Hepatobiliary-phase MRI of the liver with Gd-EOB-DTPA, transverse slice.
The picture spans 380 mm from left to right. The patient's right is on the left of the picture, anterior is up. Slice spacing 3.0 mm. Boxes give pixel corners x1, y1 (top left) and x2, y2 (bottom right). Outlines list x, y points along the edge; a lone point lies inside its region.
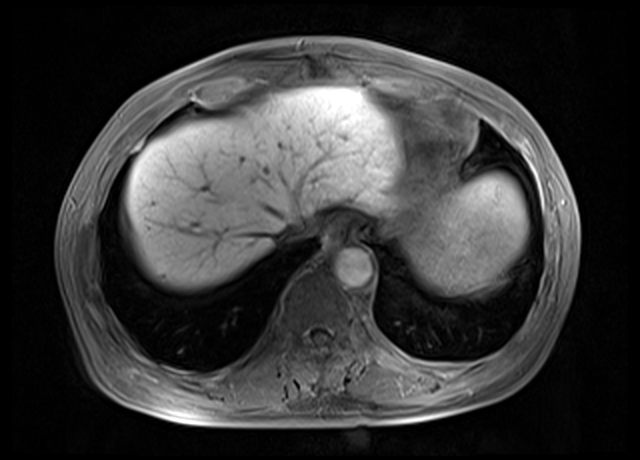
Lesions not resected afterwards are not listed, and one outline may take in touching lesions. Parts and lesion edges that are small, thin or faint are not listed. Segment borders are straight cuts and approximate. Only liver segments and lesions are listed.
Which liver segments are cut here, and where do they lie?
Segment II: outline 304,88 359,90 389,120 401,158 391,186 395,198 393,209 368,211 353,199 328,201 317,207 311,203 300,205 270,96. Segment IV is seen at outline 268,98 271,98 299,202 299,207 289,217 256,199 168,135 190,122 239,116. Segment VII is seen at outline 200,234 267,234 271,245 265,253 231,275 197,287 174,287 160,281 148,271 136,249 136,236 185,238. Segment VIII occupies outline 162,136 169,136 256,200 281,214 285,218 283,227 273,233 200,233 185,237 136,235 126,203 130,172 144,148.
This slice passes through no resected lesion.